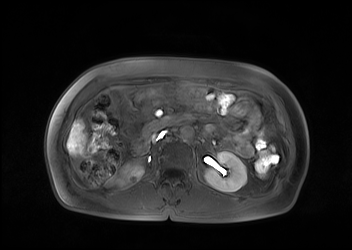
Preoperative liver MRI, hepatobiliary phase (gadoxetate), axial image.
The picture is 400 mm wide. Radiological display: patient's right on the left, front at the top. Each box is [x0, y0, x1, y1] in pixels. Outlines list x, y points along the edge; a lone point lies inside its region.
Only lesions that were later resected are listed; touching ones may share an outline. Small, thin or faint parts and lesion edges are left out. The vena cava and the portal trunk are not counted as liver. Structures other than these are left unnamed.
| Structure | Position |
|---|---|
| liver | outline 77,120 81,120 83,122 84,134 83,135 81,144 77,152 76,153 71,153 68,149 68,141 73,126 75,124 |
| right paraspinal musculature | (144, 196) |
| left paraspinal musculature | (197, 200) |